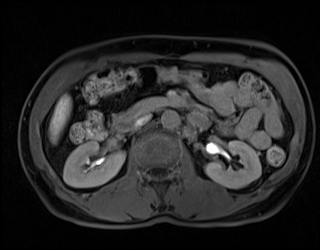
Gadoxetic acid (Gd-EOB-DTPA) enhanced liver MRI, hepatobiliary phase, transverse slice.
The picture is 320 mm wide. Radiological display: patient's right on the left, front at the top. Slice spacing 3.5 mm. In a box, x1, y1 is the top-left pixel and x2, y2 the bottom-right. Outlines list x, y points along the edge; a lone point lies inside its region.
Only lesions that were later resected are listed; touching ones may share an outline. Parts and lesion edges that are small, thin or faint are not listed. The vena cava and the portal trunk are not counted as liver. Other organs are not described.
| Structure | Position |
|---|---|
| liver | x1=49 y1=92 x2=71 y2=146 |
| right paraspinal muscle group | x1=89 y1=188 x2=159 y2=221 |
| left paraspinal muscle group | x1=167 y1=185 x2=233 y2=217 |
This slice passes through no resected lesion.